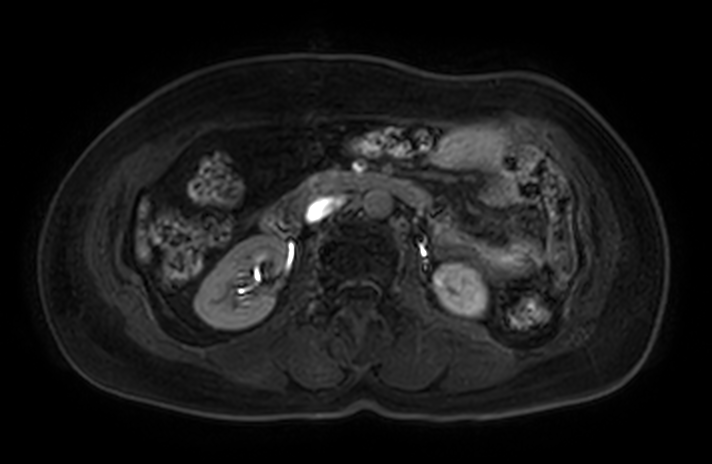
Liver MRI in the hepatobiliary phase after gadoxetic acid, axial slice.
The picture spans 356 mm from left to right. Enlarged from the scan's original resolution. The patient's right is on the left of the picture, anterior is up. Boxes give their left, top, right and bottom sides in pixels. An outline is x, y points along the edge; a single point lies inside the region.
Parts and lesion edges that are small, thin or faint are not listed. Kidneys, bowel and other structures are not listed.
The right paraspinal musculature is seen at outline (310, 326) (319, 328) (324, 336) (339, 330) (353, 342) (351, 363) (337, 366) (343, 377) (323, 389) (302, 385) (287, 369) (283, 370) (285, 387) (250, 385) (210, 359) (216, 348) (275, 338) (294, 328). The left paraspinal musculature occupies outline (412, 326) (511, 350) (517, 365) (501, 381) (477, 389) (444, 385) (449, 371) (438, 373) (419, 389) (394, 389) (380, 379) (384, 362) (378, 346) (388, 330) (401, 336).